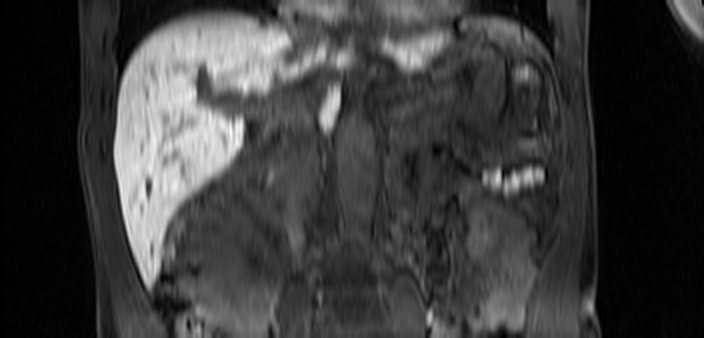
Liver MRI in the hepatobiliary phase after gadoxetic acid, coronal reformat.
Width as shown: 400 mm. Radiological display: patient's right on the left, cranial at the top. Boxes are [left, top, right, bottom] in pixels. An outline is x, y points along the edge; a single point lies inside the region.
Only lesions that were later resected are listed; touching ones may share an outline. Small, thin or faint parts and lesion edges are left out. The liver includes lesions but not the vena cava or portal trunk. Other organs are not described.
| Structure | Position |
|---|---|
| liver | outline 186,11 243,11 283,33 289,58 318,48 351,48 351,56 337,80 339,104 328,131 318,120 318,75 309,69 279,78 268,94 217,101 243,117 241,146 165,223 157,278 148,289 128,241 114,162 120,85 140,43 and outline 421,32 442,32 445,40 439,51 433,52 422,68 413,68 409,73 386,51 384,43 394,42 397,37 418,37 |
No resected lesion lies on this slice.